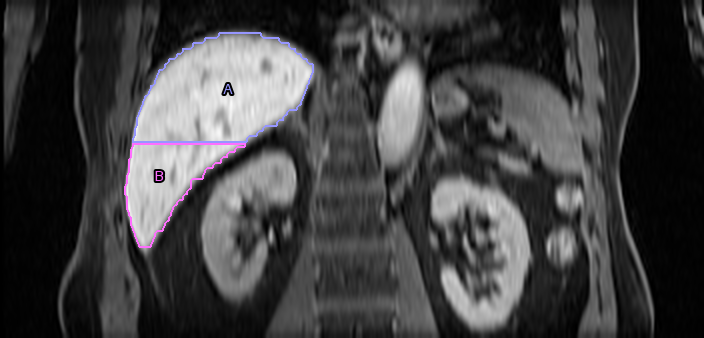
Preoperative liver MRI, hepatobiliary phase (gadoxetate), coronal reconstruction from the axial series, with lettered outlines.
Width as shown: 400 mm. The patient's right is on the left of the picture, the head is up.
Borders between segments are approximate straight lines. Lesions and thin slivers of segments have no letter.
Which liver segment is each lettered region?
A: S7
B: S6